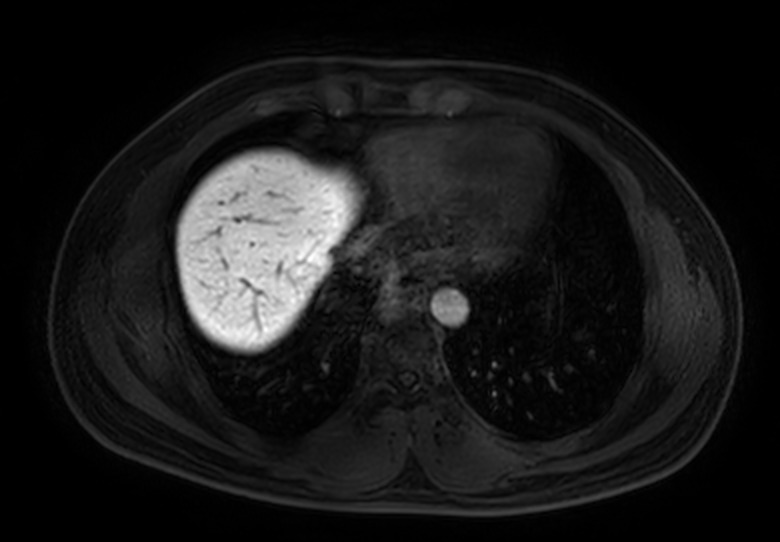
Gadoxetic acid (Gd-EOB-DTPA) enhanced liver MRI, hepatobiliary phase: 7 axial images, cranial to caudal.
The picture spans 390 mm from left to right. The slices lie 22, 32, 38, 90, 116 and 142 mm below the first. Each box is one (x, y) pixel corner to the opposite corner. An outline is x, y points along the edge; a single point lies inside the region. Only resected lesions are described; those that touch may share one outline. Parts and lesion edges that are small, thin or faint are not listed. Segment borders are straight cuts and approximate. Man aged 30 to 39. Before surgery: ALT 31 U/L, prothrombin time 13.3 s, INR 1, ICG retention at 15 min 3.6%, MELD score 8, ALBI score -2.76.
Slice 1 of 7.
Cuts segments II, IV, VII and VIII.
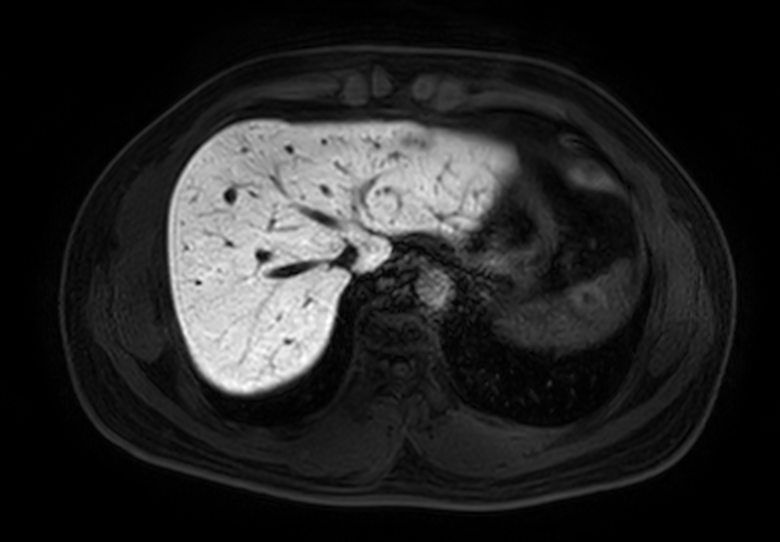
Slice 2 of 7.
Cuts segments I, II, IV, VII and VIII. Liver lesion at (402, 134) to (429, 149), in segment II, measuring 14 mm on this slice, hypointense relative to the liver.
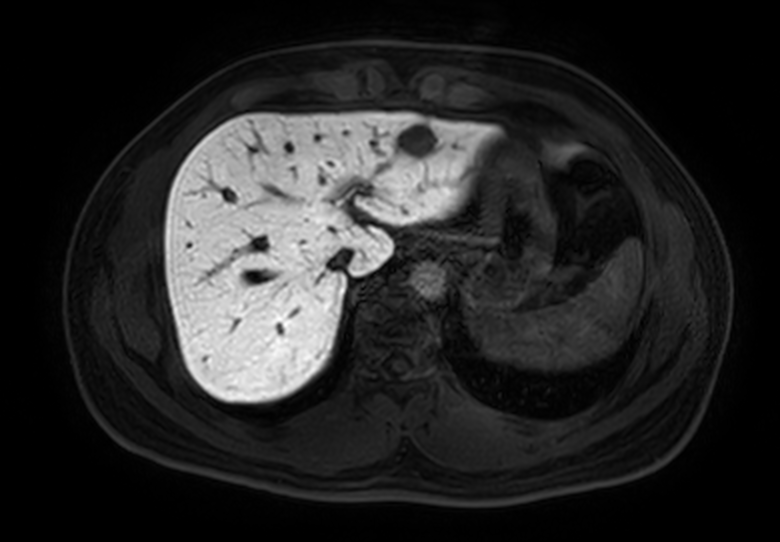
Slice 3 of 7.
Cuts segments I, II, IV, VII and VIII. Liver lesion at (398, 122) to (435, 157), located in segment II, longest diameter 20 mm here, hypointense to the surrounding liver.
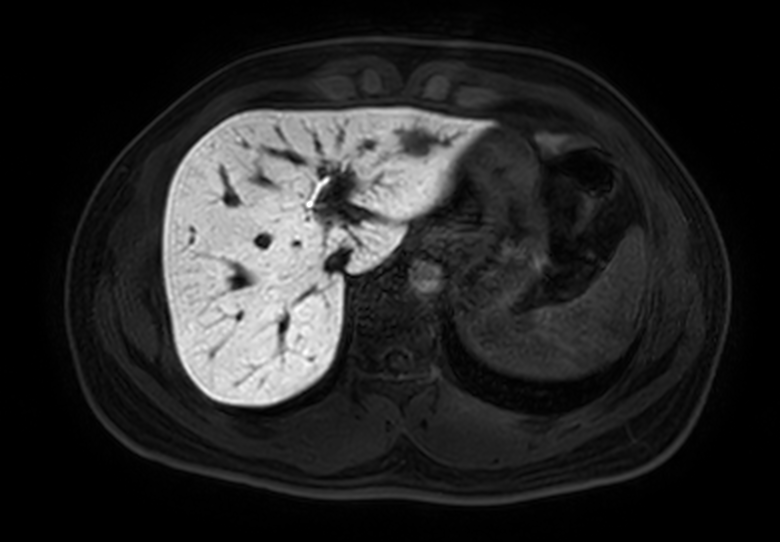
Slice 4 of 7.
Cuts segments I, III, IV, VII and VIII. Liver lesion at (400, 130) to (429, 155), lying in segment III, longest diameter 16 mm here, darker than the surrounding parenchyma.
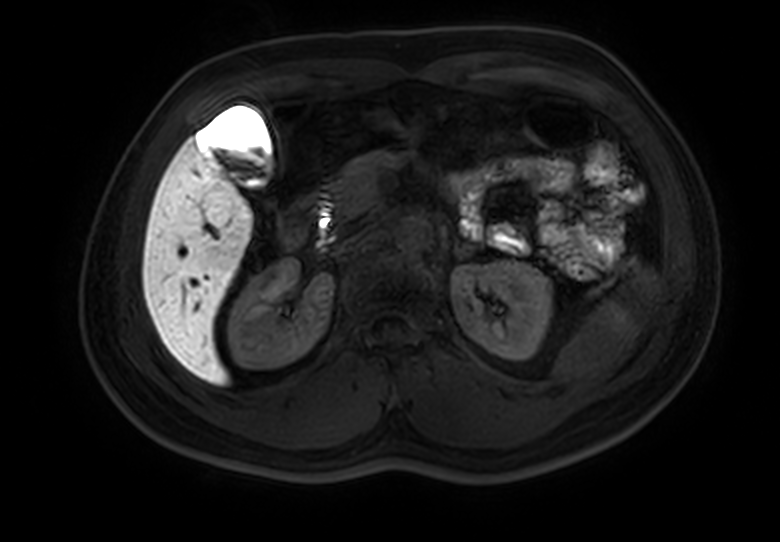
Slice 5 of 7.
Cuts segments V and VI.
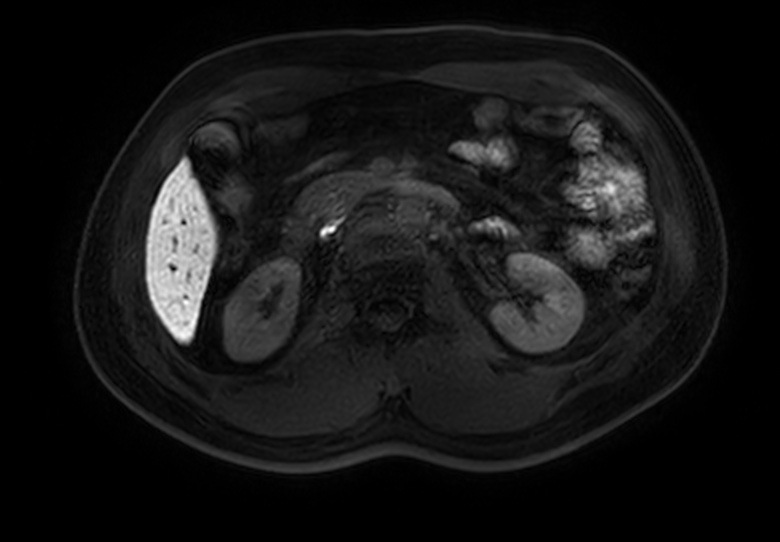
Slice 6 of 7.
Cuts the liver.
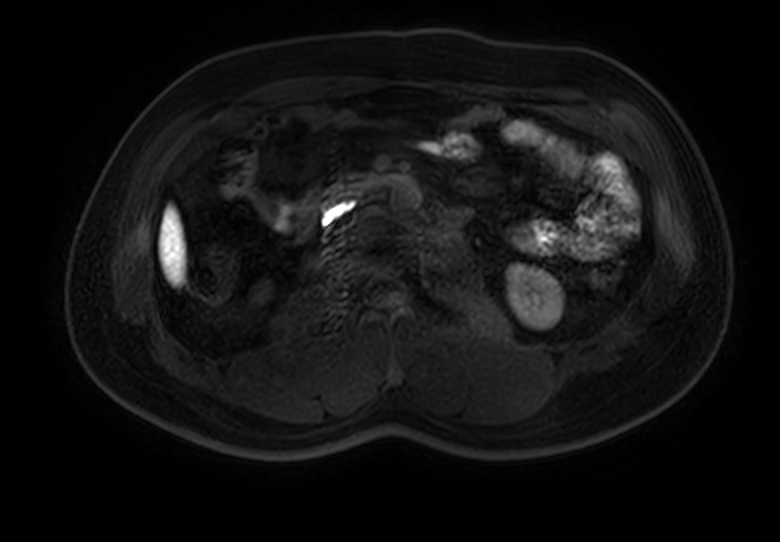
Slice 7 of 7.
Cuts the liver.
Summary: liver lesion in segment II, up to 20 mm across; later resected. Histology of the resected specimen: primary intrahepatic bile duct lymphoepithelioma-like carcinoma. Non-tumoral liver on pathology: fibrosis or cirrhosis.
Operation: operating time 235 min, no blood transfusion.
Outcome: no grade B/C post-hepatectomy liver failure.